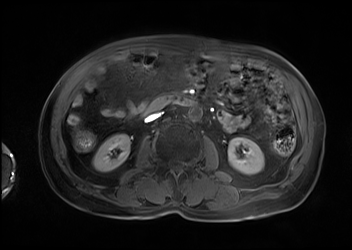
Liver MRI in the hepatobiliary phase after gadoxetic acid, axial image.
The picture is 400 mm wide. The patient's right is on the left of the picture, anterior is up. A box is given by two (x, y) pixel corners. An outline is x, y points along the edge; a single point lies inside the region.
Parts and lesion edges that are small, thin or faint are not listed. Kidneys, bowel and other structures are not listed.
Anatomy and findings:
- Right paraspinal muscle group: outline (150, 177) (158, 180) (161, 183) (167, 181) (170, 182) (172, 186) (172, 194) (167, 196) (163, 203) (155, 203) (145, 198) (140, 204) (135, 205) (124, 202) (118, 198) (117, 192) (121, 187) (134, 187) (137, 182)
- Left paraspinal muscle group: outline (196, 177) (206, 177) (221, 186) (227, 185) (235, 188) (238, 194) (237, 202) (219, 209) (210, 208) (206, 204) (214, 200) (212, 197) (205, 197) (194, 204) (188, 203) (187, 198) (183, 195) (183, 186) (188, 180) (193, 182)